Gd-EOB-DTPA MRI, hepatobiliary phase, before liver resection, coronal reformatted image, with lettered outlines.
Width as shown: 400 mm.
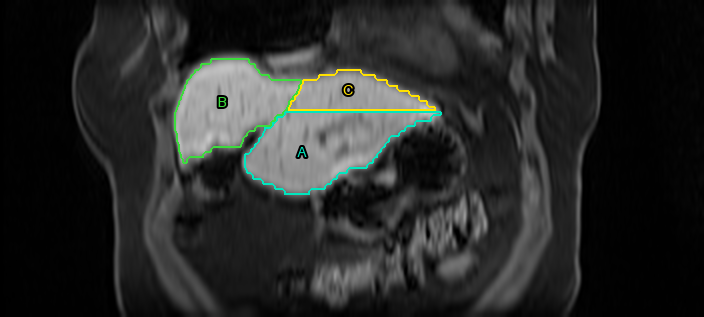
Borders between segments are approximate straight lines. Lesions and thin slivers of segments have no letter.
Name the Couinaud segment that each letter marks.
A: Couinaud segment III
B: Couinaud segment IV
C: Couinaud segment II